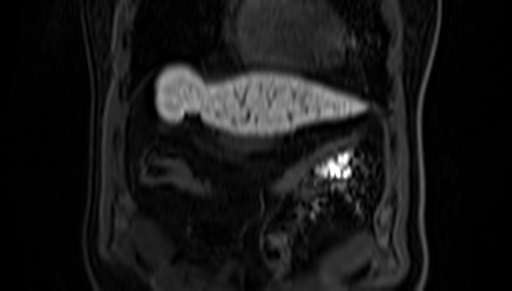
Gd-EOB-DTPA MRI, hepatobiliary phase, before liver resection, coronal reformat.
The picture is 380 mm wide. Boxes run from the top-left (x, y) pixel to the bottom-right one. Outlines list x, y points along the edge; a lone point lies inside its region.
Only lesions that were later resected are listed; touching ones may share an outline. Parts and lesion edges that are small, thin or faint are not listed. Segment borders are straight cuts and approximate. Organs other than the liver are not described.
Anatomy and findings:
- S2: outline 256,69 293,73 295,77 303,77 305,81 312,81 315,85 322,85 325,89 342,93 343,96 216,96 224,81 240,77 242,73 254,73
- S3: outline 209,97 352,97 363,107 349,116 311,120 309,124 299,124 287,132 244,136 242,132 226,132 204,120 198,109
- S4: outline 176,65 195,73 205,85 223,83 215,96 209,96 194,112 185,112 179,120 166,120 156,103 156,86 162,73 166,69 174,69
No resected lesion lies on this slice.